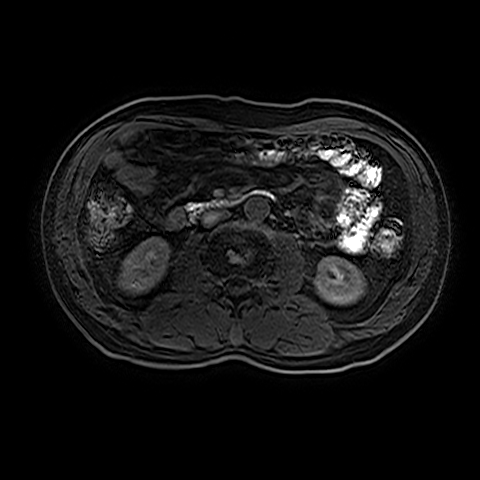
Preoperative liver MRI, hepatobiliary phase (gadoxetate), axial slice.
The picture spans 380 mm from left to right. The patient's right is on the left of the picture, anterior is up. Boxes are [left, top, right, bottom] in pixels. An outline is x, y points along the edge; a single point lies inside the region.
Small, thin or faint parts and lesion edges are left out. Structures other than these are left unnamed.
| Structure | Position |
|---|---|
| right back muscle group (paraspinal) | outline 198,293 205,295 230,315 228,331 221,344 213,347 197,345 192,349 172,348 156,342 145,333 141,326 142,317 179,310 191,302 |
| left back muscle group (paraspinal) | outline 249,307 259,308 265,312 294,311 323,323 333,332 329,347 327,350 305,356 281,356 272,350 266,351 253,347 243,332 242,313 |